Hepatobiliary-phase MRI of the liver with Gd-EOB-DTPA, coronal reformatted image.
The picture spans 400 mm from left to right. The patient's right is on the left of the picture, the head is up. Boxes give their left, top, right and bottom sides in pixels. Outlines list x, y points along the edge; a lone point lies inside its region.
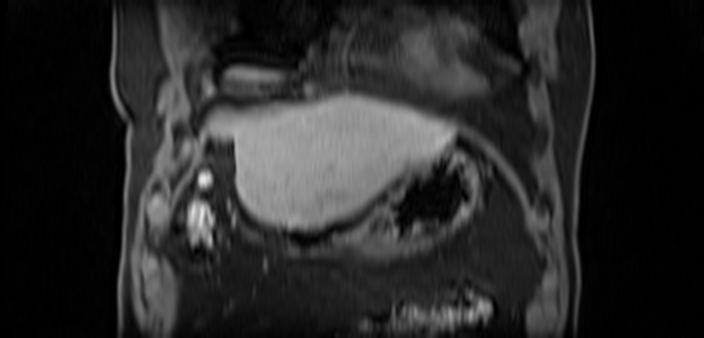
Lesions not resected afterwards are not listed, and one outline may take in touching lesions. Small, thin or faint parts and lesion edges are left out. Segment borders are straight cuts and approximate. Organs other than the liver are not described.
{"S2": "outline (333, 95) (384, 100) (387, 106) (406, 106) (449, 125) (212, 125) (213, 121) (249, 121) (276, 106) (302, 111)", "S3": "outline (211, 126) (450, 126) (455, 135) (437, 157) (419, 157) (416, 168) (399, 173) (350, 216) (342, 216) (340, 221) (323, 221) (320, 226) (273, 226) (246, 209) (234, 183) (234, 138) (219, 136) (216, 131) (210, 131)", "S4": "outline (255, 106) (275, 106) (275, 109) (265, 110) (262, 115) (251, 115) (249, 120) (213, 120) (209, 131) (204, 130) (208, 125) (208, 122) (204, 120) (205, 116) (214, 116) (217, 111) (252, 111)"}
No lesion that was later resected is cut by this slice.